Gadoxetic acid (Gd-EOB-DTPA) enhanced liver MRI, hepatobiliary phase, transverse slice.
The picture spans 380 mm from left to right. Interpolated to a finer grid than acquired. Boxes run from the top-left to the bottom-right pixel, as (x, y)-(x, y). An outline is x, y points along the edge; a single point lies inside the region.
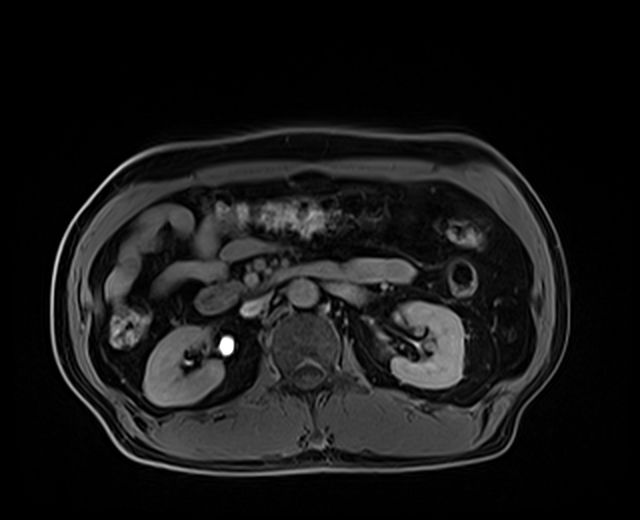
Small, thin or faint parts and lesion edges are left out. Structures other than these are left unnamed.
The right paraspinal muscle group (erector spinae) occupies (158, 400)-(307, 457). The left paraspinal muscle group (erector spinae) occupies (316, 394)-(473, 455).